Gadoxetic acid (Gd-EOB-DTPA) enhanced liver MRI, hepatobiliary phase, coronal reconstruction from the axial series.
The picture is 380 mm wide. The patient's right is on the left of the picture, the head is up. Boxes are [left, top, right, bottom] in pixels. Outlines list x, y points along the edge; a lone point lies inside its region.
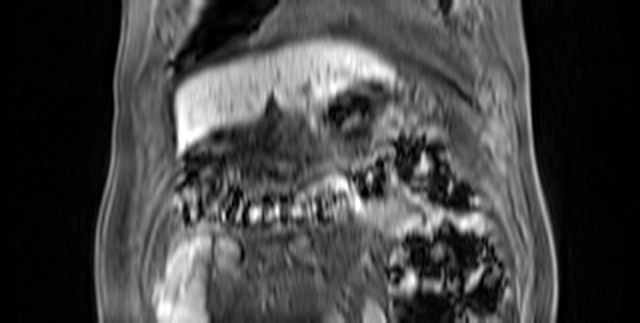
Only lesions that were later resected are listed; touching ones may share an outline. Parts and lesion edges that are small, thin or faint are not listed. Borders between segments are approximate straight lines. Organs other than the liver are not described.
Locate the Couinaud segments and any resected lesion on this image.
Segment II: (311, 60). Segment III lies at (291, 95). Segment IV: (238, 91). The hepatic lesion occupies [286, 76, 315, 110], lying in segment III, measuring 24 mm on this slice.